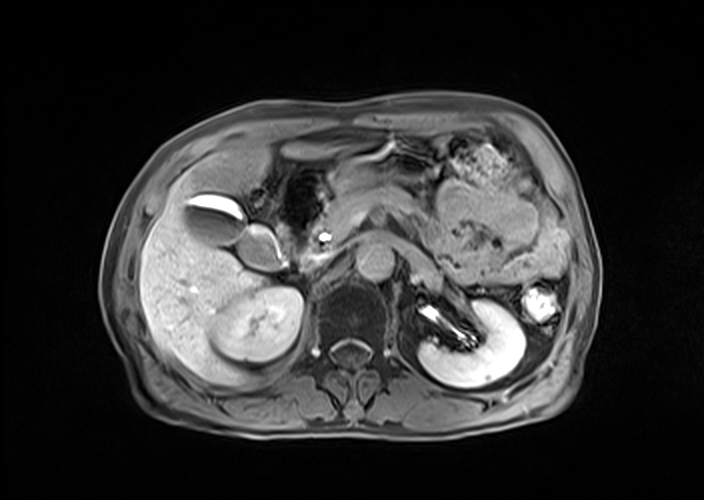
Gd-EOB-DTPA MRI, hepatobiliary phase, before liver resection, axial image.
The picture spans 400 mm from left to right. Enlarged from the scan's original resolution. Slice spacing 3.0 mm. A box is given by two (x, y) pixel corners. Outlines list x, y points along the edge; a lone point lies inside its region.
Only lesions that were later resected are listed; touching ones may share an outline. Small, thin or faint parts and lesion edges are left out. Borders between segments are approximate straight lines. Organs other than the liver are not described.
Anatomy and findings:
- Couinaud segment III: (295, 150)
- Couinaud segment IV: outline (252, 148) (269, 152) (269, 169) (265, 179) (252, 187) (247, 195) (238, 197) (221, 191) (200, 191) (182, 199) (172, 193) (174, 184) (204, 158)
- Couinaud segment V: outline (170, 192) (183, 200) (181, 219) (187, 233) (200, 244) (233, 256) (251, 279) (243, 291) (223, 303) (148, 321) (140, 291) (142, 254)
- Couinaud segment VI: outline (224, 302) (213, 314) (207, 343) (220, 362) (241, 374) (243, 379) (239, 383) (216, 383) (198, 375) (175, 353) (158, 345) (148, 323)